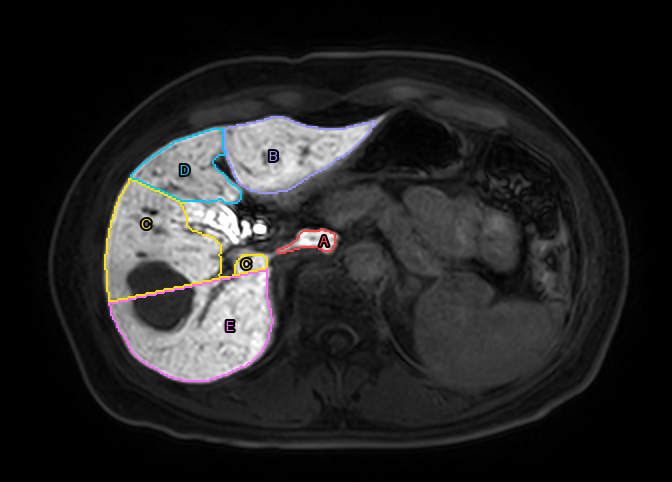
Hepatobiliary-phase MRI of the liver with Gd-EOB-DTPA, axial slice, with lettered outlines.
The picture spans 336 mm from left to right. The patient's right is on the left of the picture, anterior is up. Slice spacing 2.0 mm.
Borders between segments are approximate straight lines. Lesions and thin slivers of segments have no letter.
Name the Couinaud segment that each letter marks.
A: S1
B: S3
C: S5
D: S4
E: S6